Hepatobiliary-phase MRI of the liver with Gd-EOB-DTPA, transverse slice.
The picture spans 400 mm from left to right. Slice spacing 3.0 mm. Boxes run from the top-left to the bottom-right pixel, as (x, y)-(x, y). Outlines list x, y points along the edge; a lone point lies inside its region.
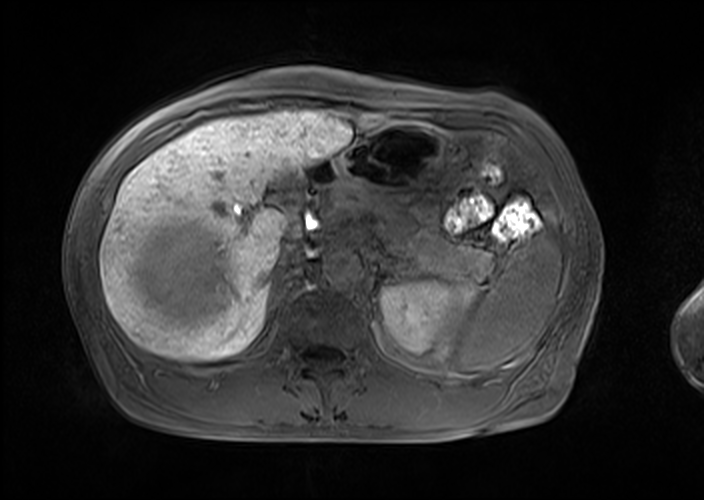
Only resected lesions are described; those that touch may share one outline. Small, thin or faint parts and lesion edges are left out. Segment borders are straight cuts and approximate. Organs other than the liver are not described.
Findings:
- S3: outline (358, 112) (363, 112) (364, 114) (389, 114) (392, 118) (401, 119) (396, 119) (391, 123) (386, 123) (385, 125) (382, 125) (373, 131) (368, 131) (365, 135) (362, 135) (361, 133) (354, 133) (354, 122) (356, 121) (356, 114)
- S4: outline (280, 110) (335, 112) (347, 120) (353, 135) (341, 149) (315, 165) (300, 165) (283, 181) (268, 183) (270, 178) (240, 120)
- S5: outline (218, 118) (241, 118) (239, 123) (269, 178) (263, 194) (265, 201) (281, 212) (285, 220) (285, 231) (277, 243) (272, 243) (146, 161) (168, 142)
- S6: outline (144, 160) (272, 244) (277, 244) (279, 255) (273, 264) (267, 313) (255, 337) (231, 355) (213, 361) (154, 355) (132, 341) (108, 313) (98, 281) (100, 246) (120, 180)
- Focal liver lesion: (132, 216)-(237, 335); located in S6; measuring 71 mm on this slice; hypointense to the surrounding liver